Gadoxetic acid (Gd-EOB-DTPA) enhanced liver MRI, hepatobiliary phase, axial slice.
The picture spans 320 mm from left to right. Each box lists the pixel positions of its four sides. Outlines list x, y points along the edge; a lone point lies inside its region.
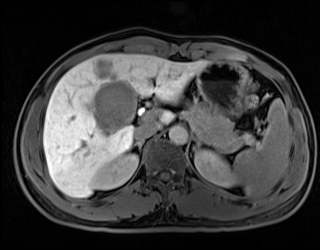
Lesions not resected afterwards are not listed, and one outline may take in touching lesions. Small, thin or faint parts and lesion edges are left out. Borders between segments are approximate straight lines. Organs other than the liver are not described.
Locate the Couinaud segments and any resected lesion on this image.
Segment 1 occupies left=161, top=111, right=173, bottom=123. Segment 3 occupies left=154, top=58, right=207, bottom=99. Segment 4: outline (108, 54) (139, 54) (160, 58) (155, 76) (151, 79) (153, 91) (148, 95) (143, 95) (137, 91) (136, 94) (99, 56). Segment 5 is seen at outline (95, 57) (99, 57) (138, 96) (138, 103) (130, 124) (132, 128) (131, 138) (44, 142) (46, 112) (54, 89) (69, 70). Segment 6 is seen at left=44, top=139, right=131, bottom=196. The liver lesion is seen at left=85, top=57, right=138, bottom=137, located in segment 5, 81 mm across on this slice, hypointense to the surrounding liver.